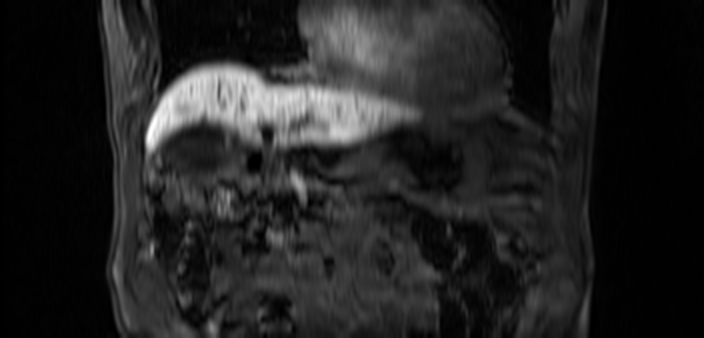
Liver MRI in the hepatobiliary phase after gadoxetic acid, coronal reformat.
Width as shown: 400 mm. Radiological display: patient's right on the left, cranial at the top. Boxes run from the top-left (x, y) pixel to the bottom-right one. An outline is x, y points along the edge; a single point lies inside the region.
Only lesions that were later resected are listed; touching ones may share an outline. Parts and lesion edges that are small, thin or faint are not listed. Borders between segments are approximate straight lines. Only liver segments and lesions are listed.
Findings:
- Couinaud segment II: (284, 85) to (421, 126)
- Couinaud segment III: (274, 126) to (385, 142)
- Couinaud segment IV: (188, 63) to (297, 142)
- Couinaud segment VIII: (146, 74) to (191, 142)